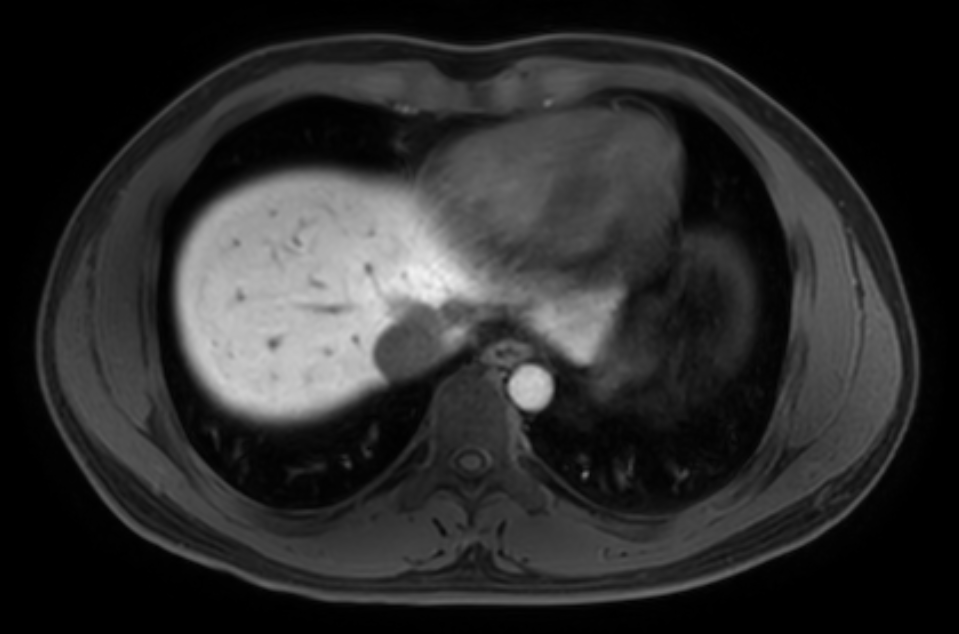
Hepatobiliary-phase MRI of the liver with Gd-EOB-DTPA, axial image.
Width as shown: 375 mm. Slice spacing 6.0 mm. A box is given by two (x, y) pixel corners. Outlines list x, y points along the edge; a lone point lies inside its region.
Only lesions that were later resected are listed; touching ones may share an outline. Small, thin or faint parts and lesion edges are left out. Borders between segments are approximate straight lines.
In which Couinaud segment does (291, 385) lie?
S7.
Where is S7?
Outline (345, 349) (371, 349) (378, 378) (335, 403) (303, 414) (260, 414) (228, 403) (196, 366) (199, 360) (310, 356).
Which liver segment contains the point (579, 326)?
S2.
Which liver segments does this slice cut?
S2, S4, S7 and S8.